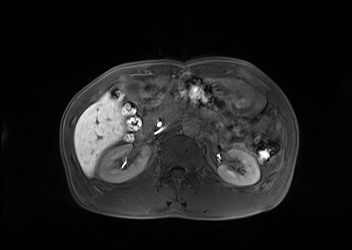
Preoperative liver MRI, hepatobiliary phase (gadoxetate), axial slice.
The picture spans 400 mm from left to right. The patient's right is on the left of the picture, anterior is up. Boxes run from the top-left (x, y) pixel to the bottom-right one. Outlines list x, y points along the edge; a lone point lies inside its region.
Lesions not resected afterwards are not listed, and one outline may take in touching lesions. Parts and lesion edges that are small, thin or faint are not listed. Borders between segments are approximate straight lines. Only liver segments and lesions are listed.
S5 occupies outline 108,90 110,90 109,97 117,101 124,121 125,133 122,137 83,114 83,112 89,106 98,100. S6 lies at outline 82,114 120,138 99,154 95,161 95,167 91,176 87,176 82,170 74,147 74,131.
This slice passes through no resected lesion.